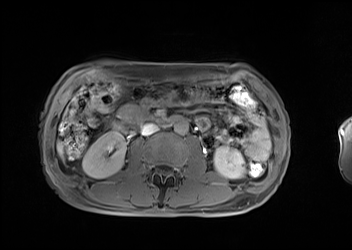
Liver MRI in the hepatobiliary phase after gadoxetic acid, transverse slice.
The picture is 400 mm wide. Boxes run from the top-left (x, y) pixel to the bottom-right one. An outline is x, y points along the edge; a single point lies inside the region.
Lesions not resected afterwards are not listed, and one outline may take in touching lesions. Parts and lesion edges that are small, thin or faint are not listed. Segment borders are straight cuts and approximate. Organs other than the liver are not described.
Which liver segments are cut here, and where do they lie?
Couinaud segment VI lies at (60, 150).
No lesion that was later resected is cut by this slice.